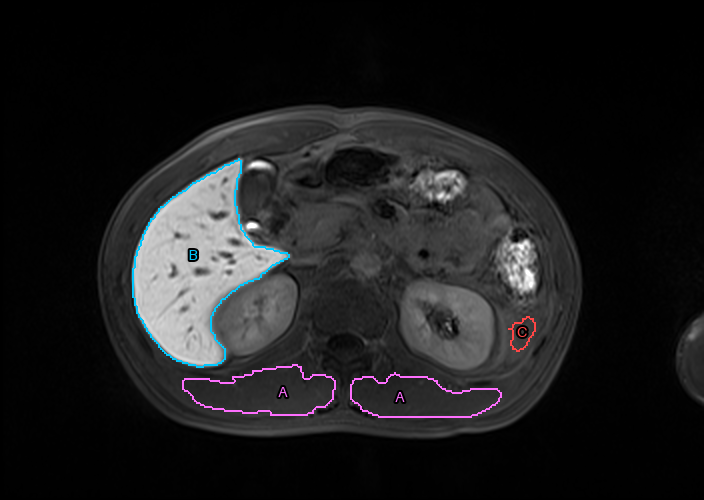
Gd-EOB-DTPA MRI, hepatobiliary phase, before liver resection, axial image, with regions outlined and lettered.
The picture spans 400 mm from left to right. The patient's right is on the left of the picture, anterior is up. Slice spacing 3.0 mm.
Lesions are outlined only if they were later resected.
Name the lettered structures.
A: paraspinal musculature
B: liver
C: spleen